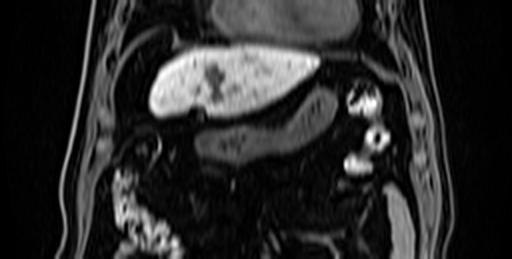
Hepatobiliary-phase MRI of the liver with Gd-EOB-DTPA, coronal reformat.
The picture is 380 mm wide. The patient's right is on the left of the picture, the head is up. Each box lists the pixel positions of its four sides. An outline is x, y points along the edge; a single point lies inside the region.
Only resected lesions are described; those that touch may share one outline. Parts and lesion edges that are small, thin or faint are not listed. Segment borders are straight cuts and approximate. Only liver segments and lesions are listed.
Segment II occupies outline (202, 45) (301, 45) (311, 53) (319, 53) (319, 63) (315, 71) (298, 84) (196, 84) (200, 79). Segment III is seen at outline (195, 85) (297, 85) (297, 87) (284, 96) (271, 100) (269, 104) (261, 104) (257, 112) (243, 112) (241, 116) (208, 116) (206, 110) (200, 108) (198, 104) (193, 104) (190, 108). Segment IV lies at outline (200, 45) (199, 79) (193, 86) (189, 112) (175, 112) (173, 116) (154, 116) (148, 99) (148, 94) (152, 91) (150, 86) (160, 75) (160, 69) (166, 67) (166, 61) (172, 59) (170, 53) (186, 53) (188, 49) (198, 49). The focal liver lesion is seen at outline (208, 61) (217, 61) (225, 74) (225, 79) (221, 82) (220, 92) (213, 92) (204, 79) (204, 65), lying in segment II, 25 mm across on this slice, hypointense relative to the liver.